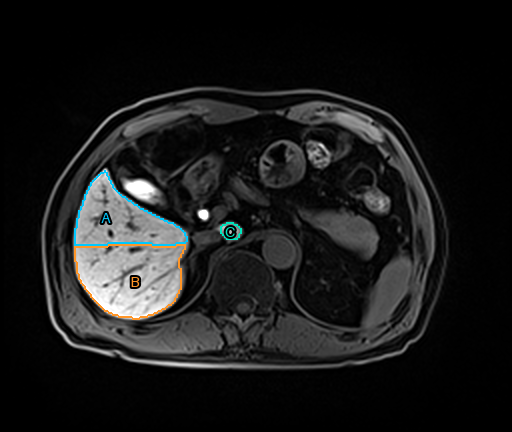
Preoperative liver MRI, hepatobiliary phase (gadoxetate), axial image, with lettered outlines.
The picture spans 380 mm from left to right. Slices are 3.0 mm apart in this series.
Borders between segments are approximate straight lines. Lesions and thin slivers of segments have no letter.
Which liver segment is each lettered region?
A: segment V (right anterior section, inferior)
B: segment VI (right posterior section, inferior)
C: segment I (caudate lobe)